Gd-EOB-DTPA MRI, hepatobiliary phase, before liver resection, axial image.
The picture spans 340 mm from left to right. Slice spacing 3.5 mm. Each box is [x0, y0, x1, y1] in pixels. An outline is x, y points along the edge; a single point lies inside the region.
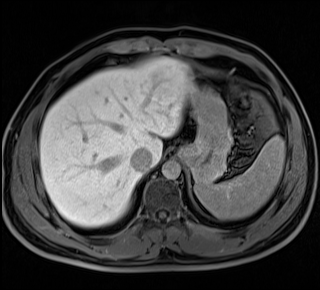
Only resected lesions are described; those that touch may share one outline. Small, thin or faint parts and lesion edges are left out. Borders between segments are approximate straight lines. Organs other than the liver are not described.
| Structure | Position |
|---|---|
| S1 | (154, 144) |
| S2 | (166, 82) |
| S4 | (117, 94) |
| S7 | (89, 195) |
| S8 | (74, 132) |